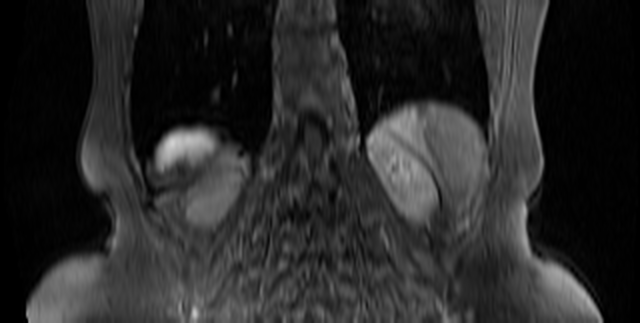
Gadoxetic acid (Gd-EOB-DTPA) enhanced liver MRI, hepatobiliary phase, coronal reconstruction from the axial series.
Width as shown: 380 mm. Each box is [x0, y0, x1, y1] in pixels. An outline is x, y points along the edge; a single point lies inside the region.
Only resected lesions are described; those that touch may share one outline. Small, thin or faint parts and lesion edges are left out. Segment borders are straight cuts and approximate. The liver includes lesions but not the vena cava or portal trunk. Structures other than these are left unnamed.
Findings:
- Liver: (176, 144)
- Spleen: [420, 101, 483, 216]